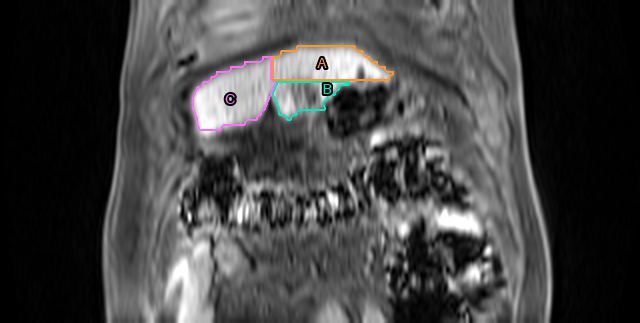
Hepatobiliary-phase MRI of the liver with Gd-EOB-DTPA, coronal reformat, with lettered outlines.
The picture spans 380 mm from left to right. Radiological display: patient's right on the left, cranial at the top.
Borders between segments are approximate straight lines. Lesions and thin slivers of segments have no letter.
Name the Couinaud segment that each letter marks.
A: Couinaud segment II
B: Couinaud segment III
C: Couinaud segment IV